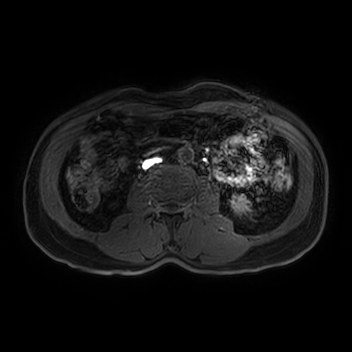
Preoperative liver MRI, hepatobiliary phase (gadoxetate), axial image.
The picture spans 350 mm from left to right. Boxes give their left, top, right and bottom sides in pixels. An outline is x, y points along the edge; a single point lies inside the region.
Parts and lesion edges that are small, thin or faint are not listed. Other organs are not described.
Located structures:
- Right paraspinal muscle group (erector spinae): outline (140, 218) (147, 220) (151, 227) (153, 221) (164, 222) (168, 227) (169, 236) (160, 253) (145, 257) (143, 260) (136, 260) (111, 254) (102, 248) (100, 243) (102, 237) (120, 233)
- Left paraspinal muscle group (erector spinae): outline (195, 217) (219, 231) (244, 238) (248, 243) (248, 247) (234, 260) (222, 263) (203, 262) (199, 253) (194, 256) (185, 255) (181, 250) (183, 246) (178, 236) (178, 230) (182, 223)